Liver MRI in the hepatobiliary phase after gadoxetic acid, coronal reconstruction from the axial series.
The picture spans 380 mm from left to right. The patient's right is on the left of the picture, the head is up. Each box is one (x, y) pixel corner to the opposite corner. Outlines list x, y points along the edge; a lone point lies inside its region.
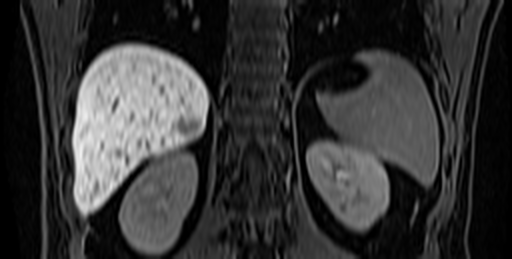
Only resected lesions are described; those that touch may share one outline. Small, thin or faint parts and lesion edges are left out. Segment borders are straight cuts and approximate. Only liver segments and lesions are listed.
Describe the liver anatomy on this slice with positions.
Segment 6 occupies outline 79,97 207,97 207,112 203,132 196,141 143,157 111,191 103,205 91,213 82,213 74,197 76,159 72,144. Segment 7 is seen at outline 116,45 149,45 151,49 161,49 171,57 179,57 203,82 207,96 80,96 80,86 90,65 100,53 104,53 106,49 114,49. The lesion lies at outline 179,113 198,113 199,114 201,118 201,128 203,132 201,136 197,138 196,141 185,141 183,137 178,136 174,128 174,122 178,120, lying in segment 6, 24 mm across on this slice, hypointense to the surrounding liver.